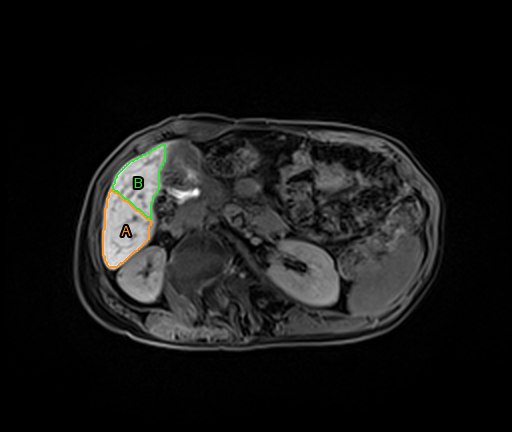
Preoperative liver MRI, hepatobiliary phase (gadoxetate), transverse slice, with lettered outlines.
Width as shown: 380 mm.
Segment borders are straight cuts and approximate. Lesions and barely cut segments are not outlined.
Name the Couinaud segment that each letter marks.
A: segment 6
B: segment 5